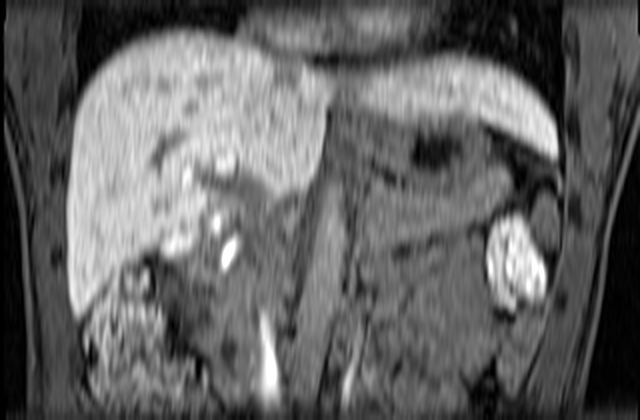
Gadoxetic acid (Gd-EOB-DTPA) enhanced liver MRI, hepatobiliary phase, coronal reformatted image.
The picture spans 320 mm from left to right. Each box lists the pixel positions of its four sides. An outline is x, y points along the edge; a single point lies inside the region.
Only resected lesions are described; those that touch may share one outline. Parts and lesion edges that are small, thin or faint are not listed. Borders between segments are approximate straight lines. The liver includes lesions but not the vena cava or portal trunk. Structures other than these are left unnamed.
The liver occupies box left=68, top=28, right=331, bottom=314 and outline (407, 63) (496, 63) (499, 70) (508, 70) (533, 92) (551, 120) (555, 159) (528, 139) (519, 139) (506, 125) (465, 118) (462, 111) (447, 111) (444, 118) (389, 118) (386, 111) (371, 111) (360, 96) (364, 78) (375, 70) (404, 70). The spleen occupies left=538, top=196, right=559, bottom=244.